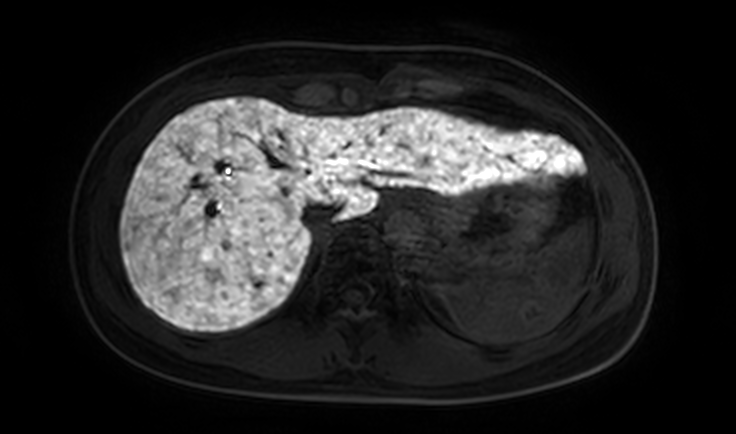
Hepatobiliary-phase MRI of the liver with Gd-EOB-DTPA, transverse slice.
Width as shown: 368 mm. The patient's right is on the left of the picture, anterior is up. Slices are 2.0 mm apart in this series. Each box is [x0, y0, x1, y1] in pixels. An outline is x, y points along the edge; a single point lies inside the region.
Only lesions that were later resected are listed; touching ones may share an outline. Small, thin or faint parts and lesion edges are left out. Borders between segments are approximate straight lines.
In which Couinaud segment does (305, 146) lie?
Segment IV.
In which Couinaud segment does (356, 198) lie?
Segment I.
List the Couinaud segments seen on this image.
Segments I, II, IV, VII and VIII.
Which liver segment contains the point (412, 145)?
Segment II.